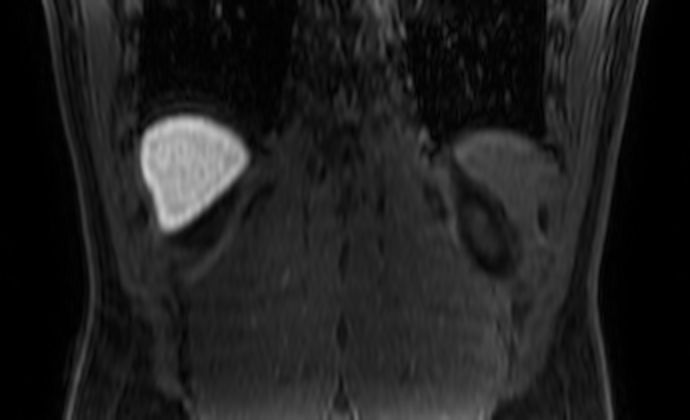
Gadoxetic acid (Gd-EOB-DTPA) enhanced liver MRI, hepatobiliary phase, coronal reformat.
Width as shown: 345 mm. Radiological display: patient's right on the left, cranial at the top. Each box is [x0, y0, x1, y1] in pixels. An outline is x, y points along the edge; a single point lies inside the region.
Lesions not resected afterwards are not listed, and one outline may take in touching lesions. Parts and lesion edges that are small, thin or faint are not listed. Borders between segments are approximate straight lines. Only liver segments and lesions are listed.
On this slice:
- Segment VI: (180, 193)
- Segment VII: (183, 143)
This slice passes through no resected lesion.